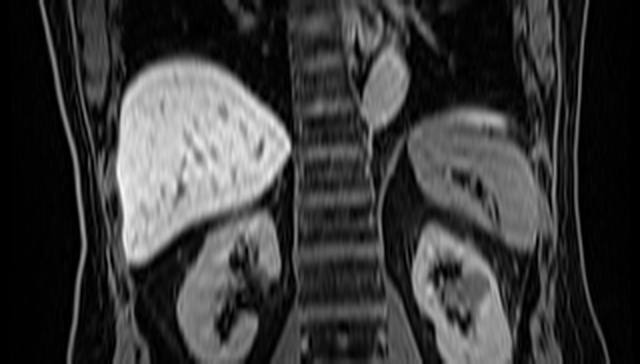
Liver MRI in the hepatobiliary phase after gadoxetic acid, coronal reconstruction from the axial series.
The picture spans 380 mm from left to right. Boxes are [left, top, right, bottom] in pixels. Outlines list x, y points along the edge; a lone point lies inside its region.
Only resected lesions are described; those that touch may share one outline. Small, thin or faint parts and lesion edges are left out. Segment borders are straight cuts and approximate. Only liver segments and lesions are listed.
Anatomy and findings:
- Segment II: (490, 116)
- Segment VI: outline 118,172 273,172 273,175 269,185 252,201 229,206 226,211 215,211 213,216 201,216 199,221 189,221 146,262 129,262 122,236 124,208
- Segment VII: outline 168,56 195,56 197,61 212,61 215,66 228,71 245,91 271,112 283,127 289,142 289,150 278,171 118,171 120,117 126,92 141,71 155,61 166,61